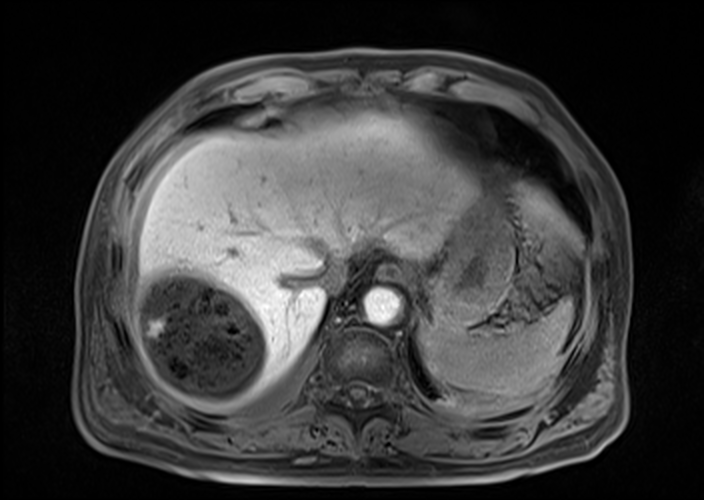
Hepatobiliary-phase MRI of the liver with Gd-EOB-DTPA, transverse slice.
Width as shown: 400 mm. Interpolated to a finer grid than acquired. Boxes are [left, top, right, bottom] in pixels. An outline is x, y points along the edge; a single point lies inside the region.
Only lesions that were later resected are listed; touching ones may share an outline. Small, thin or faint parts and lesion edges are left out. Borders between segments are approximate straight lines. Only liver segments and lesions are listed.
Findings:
- Couinaud segment II: (422, 192)
- Couinaud segment IV: (319, 183)
- Couinaud segment VII: (213, 345)
- Couinaud segment VIII: (191, 234)
- Liver lesion: [136, 268, 267, 403]; lying in Couinaud segment VII; longest diameter 86 mm here; hypointense relative to the liver